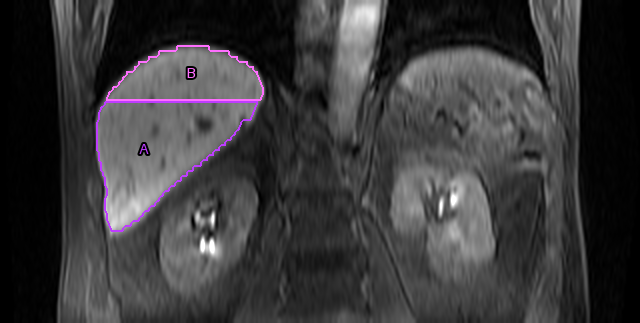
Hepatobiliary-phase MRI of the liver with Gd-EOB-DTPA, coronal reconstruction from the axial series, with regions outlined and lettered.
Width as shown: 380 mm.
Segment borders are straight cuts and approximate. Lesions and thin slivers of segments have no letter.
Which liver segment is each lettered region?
A: segment VI
B: segment VII